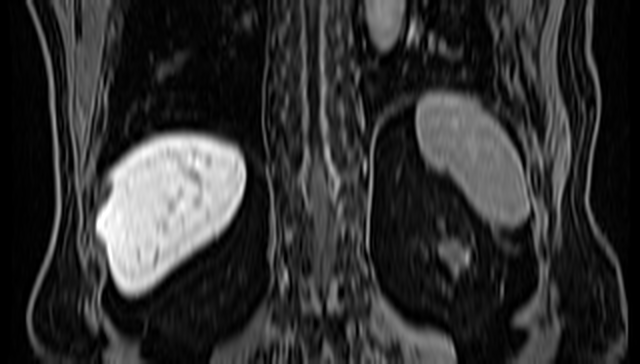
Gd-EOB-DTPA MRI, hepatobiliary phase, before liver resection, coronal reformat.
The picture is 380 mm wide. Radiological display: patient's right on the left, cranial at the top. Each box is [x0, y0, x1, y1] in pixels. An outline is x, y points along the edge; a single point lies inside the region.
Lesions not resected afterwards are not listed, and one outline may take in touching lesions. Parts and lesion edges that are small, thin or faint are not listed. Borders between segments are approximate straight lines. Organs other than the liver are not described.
Segment VI lies at [94, 166, 247, 297]. Segment VII is seen at [118, 131, 243, 166].
This slice passes through no resected lesion.